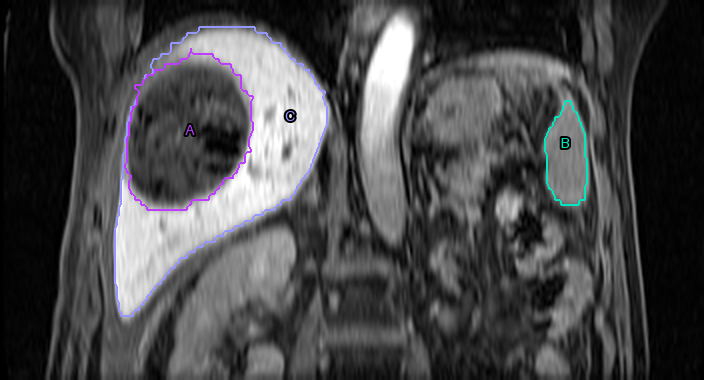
Gadoxetic acid (Gd-EOB-DTPA) enhanced liver MRI, hepatobiliary phase, coronal reformat, with lettered outlines.
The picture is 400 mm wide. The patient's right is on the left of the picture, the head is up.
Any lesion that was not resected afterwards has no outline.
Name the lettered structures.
A: focal liver lesion (later resected)
B: spleen
C: liver